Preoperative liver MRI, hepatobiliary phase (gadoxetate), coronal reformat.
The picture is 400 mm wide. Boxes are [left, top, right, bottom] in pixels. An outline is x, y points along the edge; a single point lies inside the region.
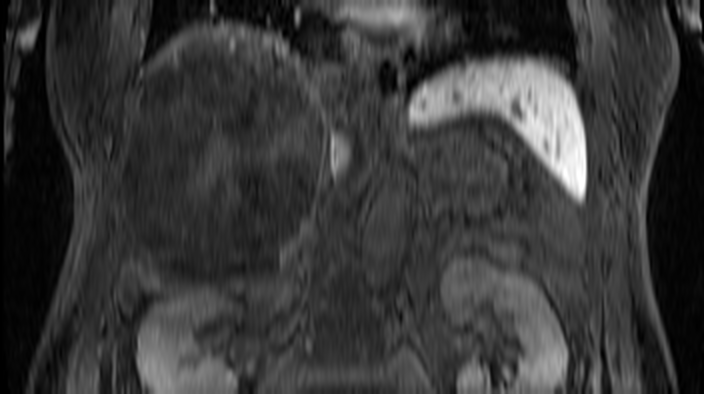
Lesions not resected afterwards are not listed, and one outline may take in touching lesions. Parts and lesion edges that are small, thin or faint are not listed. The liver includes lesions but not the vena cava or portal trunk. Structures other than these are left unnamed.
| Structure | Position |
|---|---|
| liver | box [116, 25, 329, 288] and box [332, 135, 351, 178] and outline 505,55 542,55 545,62 554,62 557,68 563,69 563,78 577,93 587,155 584,202 573,202 566,195 564,186 544,170 512,124 503,122 494,110 469,110 466,116 443,116 440,122 406,121 410,115 410,100 429,80 436,80 449,68 476,68 479,62 502,62 |
| spleen | outline 527,179 552,179 555,185 561,186 559,195 566,197 577,210 578,251 556,250 552,235 548,232 548,216 542,192 537,190 534,184 527,184 |
| hepatic lesion | [120, 31, 327, 288]; 153 mm across on this slice; hypointense relative to the liver |